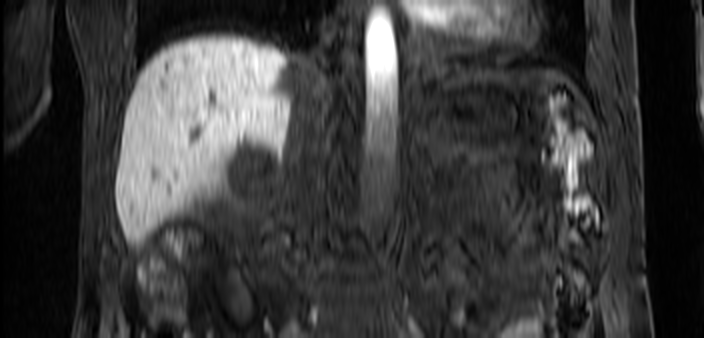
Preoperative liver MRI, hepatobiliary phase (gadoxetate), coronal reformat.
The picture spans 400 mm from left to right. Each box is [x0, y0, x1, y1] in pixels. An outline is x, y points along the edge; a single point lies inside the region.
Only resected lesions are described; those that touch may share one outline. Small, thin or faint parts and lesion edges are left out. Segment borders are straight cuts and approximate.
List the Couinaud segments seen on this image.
Segments V and VIII.
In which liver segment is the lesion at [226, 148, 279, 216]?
Segment V.
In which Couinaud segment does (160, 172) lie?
Segment V.